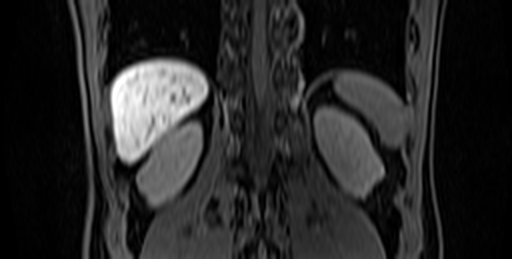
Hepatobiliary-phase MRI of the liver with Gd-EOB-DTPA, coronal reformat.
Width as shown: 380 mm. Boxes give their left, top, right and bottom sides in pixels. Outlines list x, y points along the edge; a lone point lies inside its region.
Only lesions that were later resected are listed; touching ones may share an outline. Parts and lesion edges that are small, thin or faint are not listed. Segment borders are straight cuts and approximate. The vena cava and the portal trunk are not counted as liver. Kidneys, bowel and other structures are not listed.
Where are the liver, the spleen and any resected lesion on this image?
Liver: outline (142, 61) (185, 61) (187, 65) (193, 65) (203, 74) (207, 91) (197, 108) (187, 112) (171, 128) (160, 133) (147, 146) (144, 153) (140, 153) (134, 161) (123, 161) (116, 148) (114, 136) (112, 90) (116, 78) (124, 69) (140, 65). The spleen lies at outline (347, 73) (354, 73) (357, 77) (368, 77) (386, 89) (387, 95) (394, 97) (395, 104) (401, 106) (399, 112) (403, 120) (398, 145) (389, 145) (372, 118) (360, 108) (352, 108) (350, 104) (346, 104) (336, 91) (340, 78).